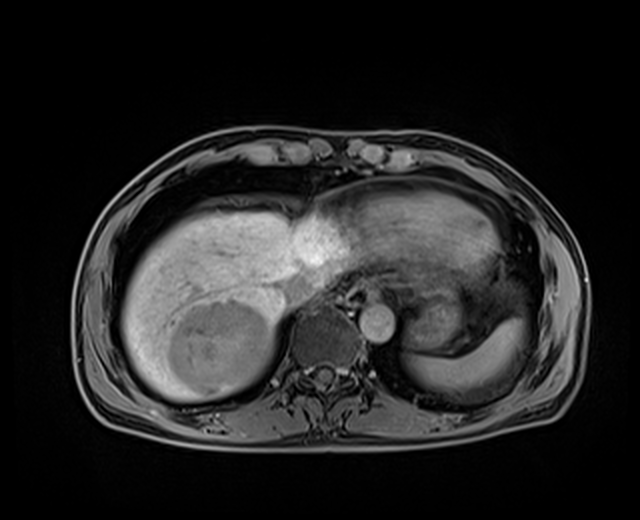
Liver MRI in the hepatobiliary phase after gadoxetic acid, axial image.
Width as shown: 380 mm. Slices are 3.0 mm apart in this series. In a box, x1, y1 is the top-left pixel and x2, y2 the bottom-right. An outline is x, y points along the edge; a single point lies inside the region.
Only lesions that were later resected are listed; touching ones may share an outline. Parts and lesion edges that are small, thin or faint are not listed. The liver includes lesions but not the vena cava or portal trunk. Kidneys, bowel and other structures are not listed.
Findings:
- Liver: outline 240,210 277,212 292,226 308,216 319,216 341,232 349,251 339,261 323,267 298,269 277,282 285,305 273,326 267,363 249,383 219,397 168,397 138,371 126,349 124,312 132,278 154,246 180,224 190,218
- Spleen: outline 508,320 519,320 523,324 519,349 497,375 483,385 469,389 440,389 424,383 406,363 410,354 426,360 459,360 475,354
- Focal liver lesion: outline 226,300 247,302 267,318 267,363 237,391 222,387 213,397 198,397 168,369 170,334 194,306 212,302 223,304; measuring 66 mm on this slice; darker than the surrounding parenchyma